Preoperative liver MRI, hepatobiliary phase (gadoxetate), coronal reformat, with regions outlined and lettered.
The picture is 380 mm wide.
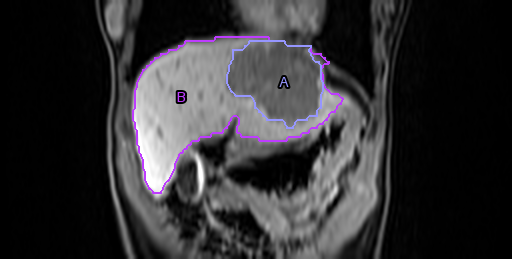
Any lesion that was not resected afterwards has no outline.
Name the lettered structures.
A: liver lesion (later resected)
B: liver